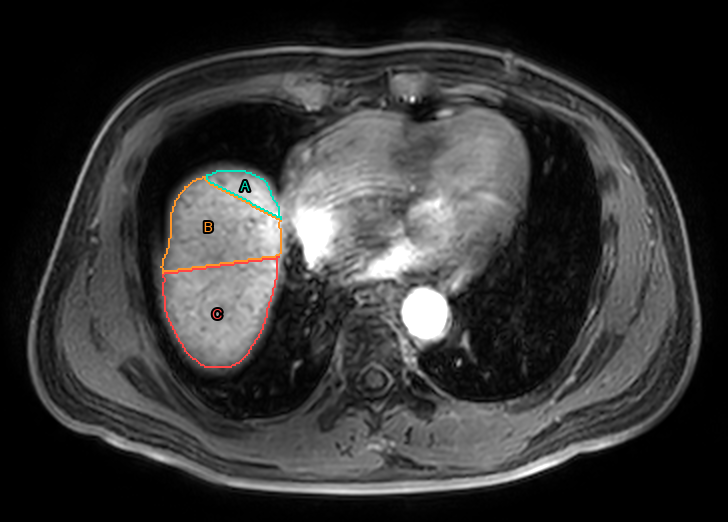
Liver MRI in the hepatobiliary phase after gadoxetic acid, axial image, with lettered outlines.
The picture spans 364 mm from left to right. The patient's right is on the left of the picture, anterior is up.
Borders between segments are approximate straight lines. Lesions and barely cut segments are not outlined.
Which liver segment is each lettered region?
A: segment IV
B: segment VIII
C: segment VII